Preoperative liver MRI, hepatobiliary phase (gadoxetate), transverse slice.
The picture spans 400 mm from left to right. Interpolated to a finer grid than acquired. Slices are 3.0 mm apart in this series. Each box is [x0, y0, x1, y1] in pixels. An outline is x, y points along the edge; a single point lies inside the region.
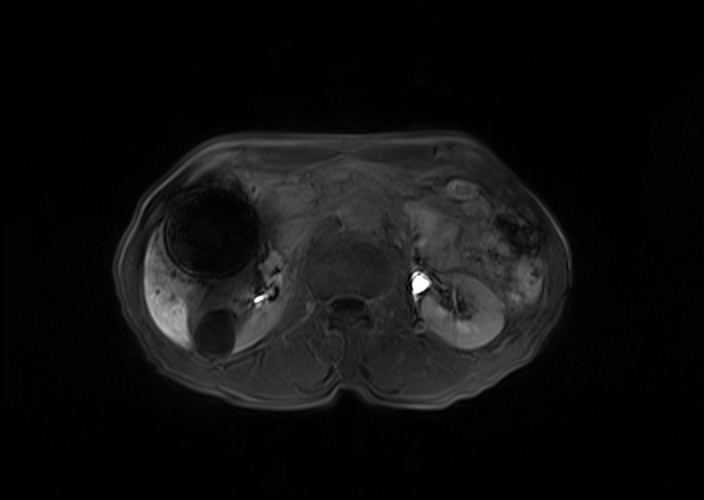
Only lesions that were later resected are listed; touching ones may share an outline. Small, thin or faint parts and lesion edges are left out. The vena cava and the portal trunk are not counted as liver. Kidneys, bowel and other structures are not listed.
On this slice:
- Liver: [144, 226, 193, 349]
- Right paraspinal musculature: (286, 367)
- Left paraspinal musculature: [358, 338, 475, 395]